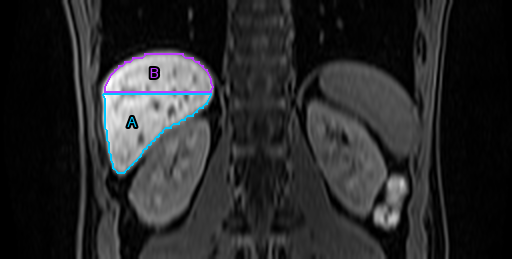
Gadoxetic acid (Gd-EOB-DTPA) enhanced liver MRI, hepatobiliary phase, coronal reconstruction from the axial series, with regions outlined and lettered.
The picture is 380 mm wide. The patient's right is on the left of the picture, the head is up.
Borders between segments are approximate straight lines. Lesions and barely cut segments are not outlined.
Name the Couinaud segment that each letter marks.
A: Couinaud segment VI
B: Couinaud segment VII